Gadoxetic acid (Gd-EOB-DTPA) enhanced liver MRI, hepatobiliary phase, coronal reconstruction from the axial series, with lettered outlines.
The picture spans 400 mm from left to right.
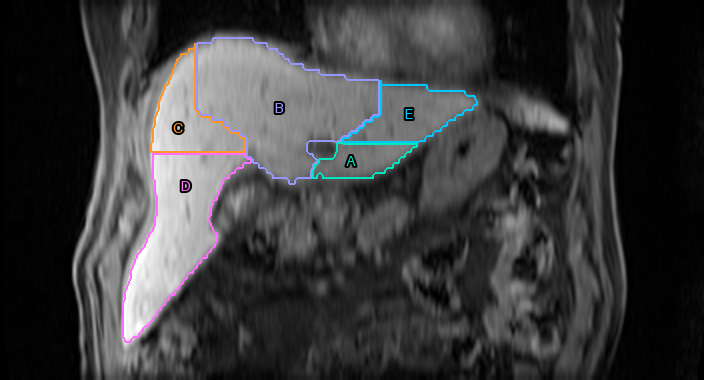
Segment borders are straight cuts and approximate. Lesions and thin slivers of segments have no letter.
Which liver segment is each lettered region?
A: Couinaud segment III
B: Couinaud segment IV
C: Couinaud segment VIII
D: Couinaud segment V
E: Couinaud segment II